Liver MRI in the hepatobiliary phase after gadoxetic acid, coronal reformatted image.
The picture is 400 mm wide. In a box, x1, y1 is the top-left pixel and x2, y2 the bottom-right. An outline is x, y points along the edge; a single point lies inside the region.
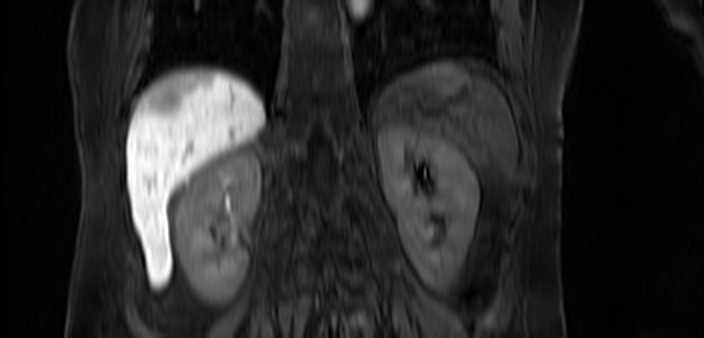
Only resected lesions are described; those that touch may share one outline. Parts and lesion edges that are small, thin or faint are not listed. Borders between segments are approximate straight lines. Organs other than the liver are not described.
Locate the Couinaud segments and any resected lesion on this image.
Segment 6 lies at outline 129,132 257,132 246,142 236,142 219,157 211,157 194,173 187,173 167,196 165,215 169,228 171,273 163,289 152,289 148,283 144,249 134,225 126,162. Segment 7 is seen at outline 192,69 226,69 229,74 246,79 247,88 263,107 263,125 259,130 130,131 140,101 158,100 169,90 176,90 179,84 191,84. Segment 8: outline 167,69 191,69 191,83 179,83 176,89 169,89 158,99 139,100 138,96.